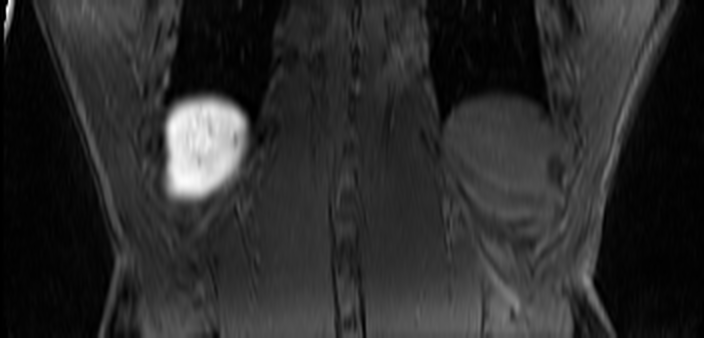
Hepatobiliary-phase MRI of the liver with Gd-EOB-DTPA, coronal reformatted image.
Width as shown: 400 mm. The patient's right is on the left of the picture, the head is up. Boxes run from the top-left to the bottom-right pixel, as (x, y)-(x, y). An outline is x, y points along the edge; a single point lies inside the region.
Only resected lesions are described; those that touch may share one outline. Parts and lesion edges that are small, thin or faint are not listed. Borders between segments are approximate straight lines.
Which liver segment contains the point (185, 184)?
Couinaud segment VI.
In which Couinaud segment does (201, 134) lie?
Couinaud segment VII.
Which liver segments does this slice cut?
Couinaud segments VI and VII.